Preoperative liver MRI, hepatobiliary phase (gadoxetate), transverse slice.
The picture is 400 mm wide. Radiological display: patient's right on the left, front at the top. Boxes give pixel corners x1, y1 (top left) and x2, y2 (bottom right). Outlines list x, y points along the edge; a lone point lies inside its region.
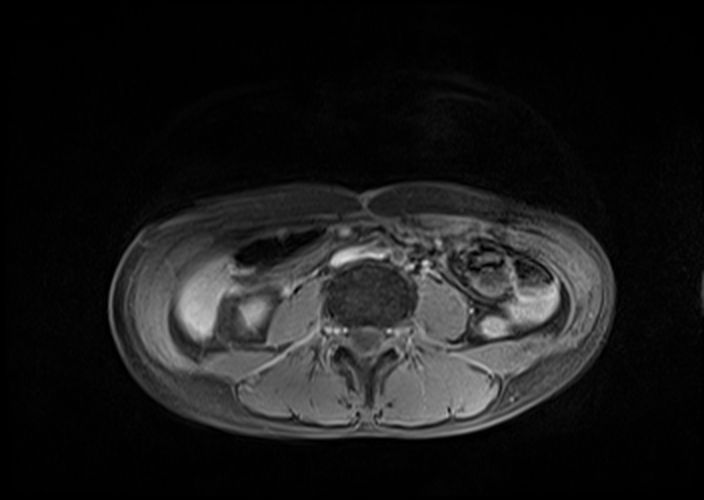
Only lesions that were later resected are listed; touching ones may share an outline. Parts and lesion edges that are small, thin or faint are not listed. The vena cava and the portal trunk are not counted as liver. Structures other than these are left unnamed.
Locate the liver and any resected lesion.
The liver occupies outline 214,260 225,262 229,281 219,302 211,339 192,339 180,321 180,300 188,280.
No lesion that was later resected is cut by this slice.